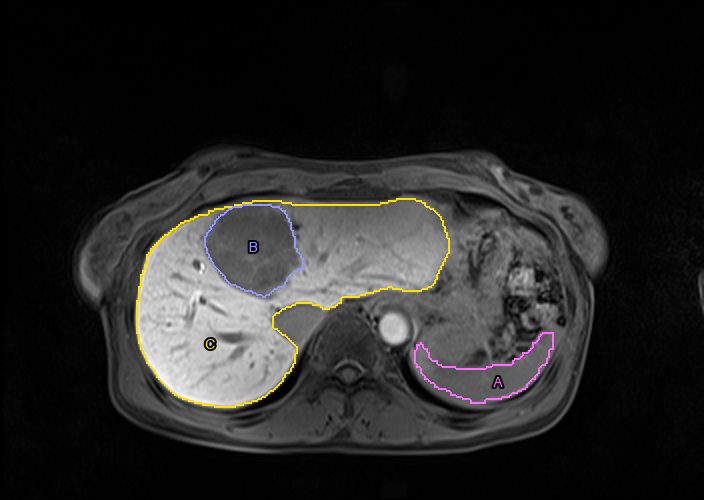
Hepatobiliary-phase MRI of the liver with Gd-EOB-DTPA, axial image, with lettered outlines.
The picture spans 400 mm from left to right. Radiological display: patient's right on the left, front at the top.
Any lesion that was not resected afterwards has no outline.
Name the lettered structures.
A: spleen
B: focal liver lesion (later resected)
C: liver